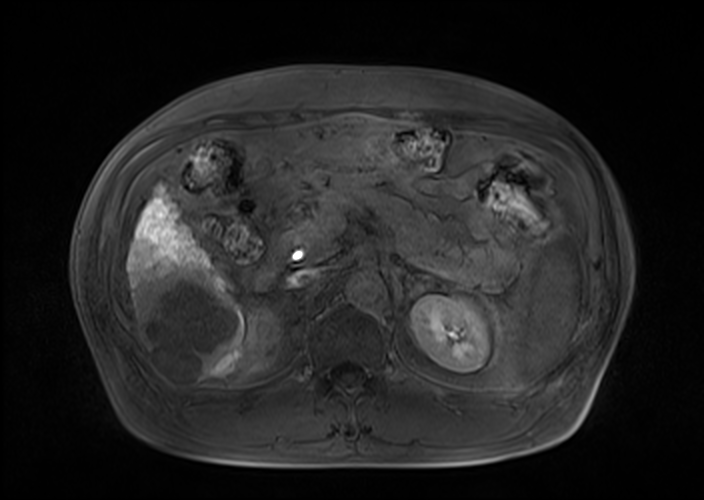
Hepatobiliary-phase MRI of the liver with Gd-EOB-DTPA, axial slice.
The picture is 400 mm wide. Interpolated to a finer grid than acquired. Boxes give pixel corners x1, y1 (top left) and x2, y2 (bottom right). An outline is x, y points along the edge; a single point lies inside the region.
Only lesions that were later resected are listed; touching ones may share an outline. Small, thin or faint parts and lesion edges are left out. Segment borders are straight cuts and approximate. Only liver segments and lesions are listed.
{"S5": "(164, 257)", "S6": "(191, 335)", "liver lesion": "x1=140 y1=278 x2=239 y2=383; lying in S6; measuring 61 mm on this slice; hypointense to the surrounding liver"}